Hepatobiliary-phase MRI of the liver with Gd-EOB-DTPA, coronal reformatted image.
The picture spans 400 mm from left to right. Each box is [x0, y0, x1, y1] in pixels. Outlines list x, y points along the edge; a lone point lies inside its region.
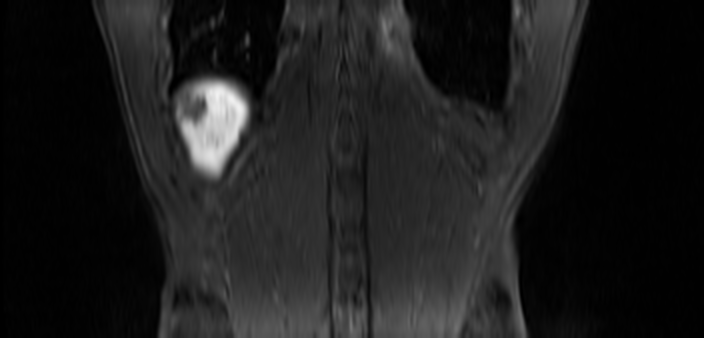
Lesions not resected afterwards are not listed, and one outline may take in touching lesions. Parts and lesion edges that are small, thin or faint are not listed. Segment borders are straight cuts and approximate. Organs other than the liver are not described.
{"segment VI": "(209, 146)", "segment VII": "(203, 102)", "hepatic lesion": "[180, 95, 207, 120]; lying in segment VII; longest diameter 19 mm here; hypointense to the surrounding liver"}